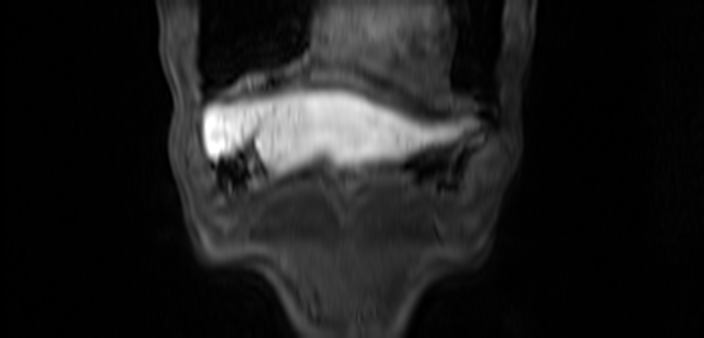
Preoperative liver MRI, hepatobiliary phase (gadoxetate), coronal reformatted image.
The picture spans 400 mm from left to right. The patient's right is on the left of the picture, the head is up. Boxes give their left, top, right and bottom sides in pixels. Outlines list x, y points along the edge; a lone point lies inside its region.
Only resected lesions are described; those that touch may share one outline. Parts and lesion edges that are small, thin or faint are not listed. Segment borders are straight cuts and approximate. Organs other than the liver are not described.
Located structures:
- Segment II: left=298, top=90, right=385, bottom=110
- Segment III: left=254, top=111, right=479, bottom=173
- Segment IV: outline (279, 90) (315, 93) (297, 110) (265, 115) (253, 142) (242, 142) (236, 152) (210, 157) (200, 133) (211, 100) (246, 100) (249, 95) (276, 95)